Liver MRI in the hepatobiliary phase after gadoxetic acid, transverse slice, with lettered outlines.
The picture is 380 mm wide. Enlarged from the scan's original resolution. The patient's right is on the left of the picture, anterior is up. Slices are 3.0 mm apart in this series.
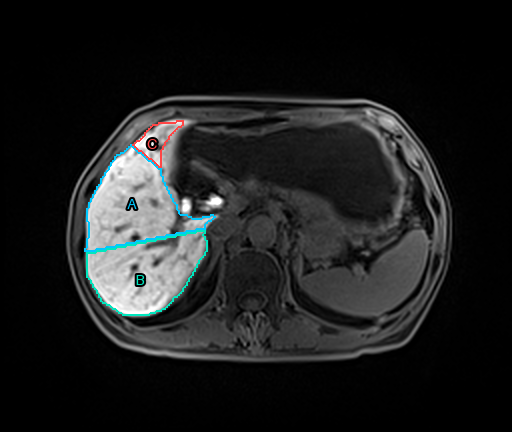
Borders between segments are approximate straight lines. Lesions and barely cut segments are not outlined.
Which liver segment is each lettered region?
A: Couinaud segment V
B: Couinaud segment VI
C: Couinaud segment IV